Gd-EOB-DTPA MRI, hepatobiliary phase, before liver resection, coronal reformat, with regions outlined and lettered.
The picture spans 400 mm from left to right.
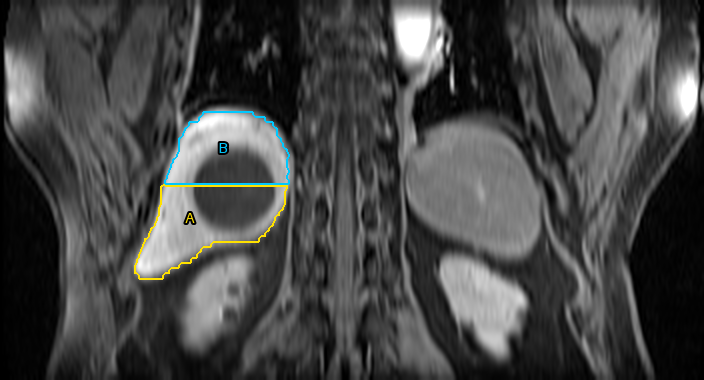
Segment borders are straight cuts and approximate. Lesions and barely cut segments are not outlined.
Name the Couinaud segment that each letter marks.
A: segment VI (right posterior section, inferior)
B: segment VII (right posterior section, superior)